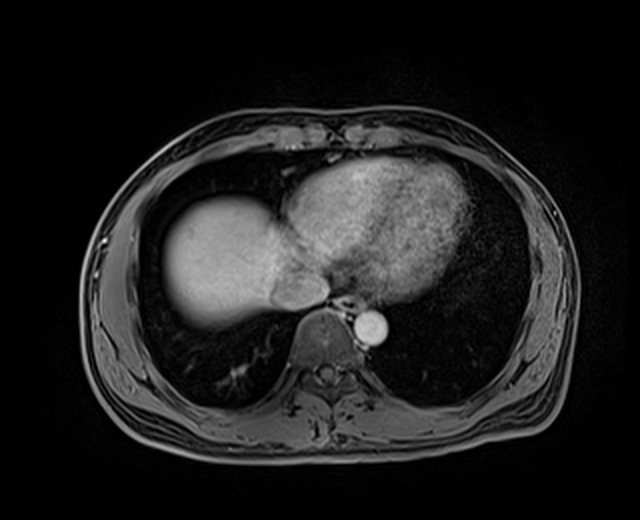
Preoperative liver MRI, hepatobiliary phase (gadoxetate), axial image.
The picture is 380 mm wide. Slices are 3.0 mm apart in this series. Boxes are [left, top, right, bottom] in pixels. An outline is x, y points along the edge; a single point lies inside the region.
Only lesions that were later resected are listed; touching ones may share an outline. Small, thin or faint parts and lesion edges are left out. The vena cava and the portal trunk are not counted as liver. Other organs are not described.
The liver occupies [166, 196, 287, 323].
No lesion that was later resected is cut by this slice.